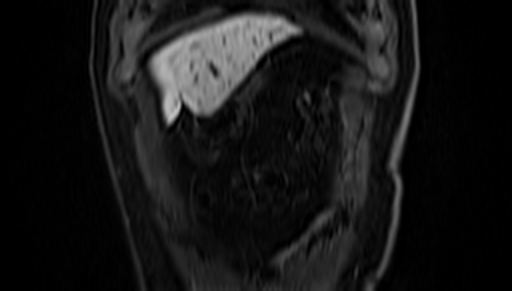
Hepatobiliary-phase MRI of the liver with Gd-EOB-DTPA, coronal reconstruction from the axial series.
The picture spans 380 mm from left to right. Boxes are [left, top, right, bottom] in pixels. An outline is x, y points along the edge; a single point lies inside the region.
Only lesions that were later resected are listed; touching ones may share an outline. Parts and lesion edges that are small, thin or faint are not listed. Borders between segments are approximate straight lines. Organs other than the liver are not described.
Segment II: outline 245,12 282,16 288,24 300,28 301,35 287,35 279,43 273,43 250,68 188,67 210,47 211,24 219,24 229,16 242,16. Segment III is seen at outline 187,68 247,69 247,71 214,112 209,112 207,116 200,116 198,112 193,112 190,106 182,100 180,82 182,73. Segment IV: outline 199,28 209,28 207,39 211,43 204,52 195,57 195,63 188,64 181,73 179,111 171,120 166,120 164,94 152,71 152,57 179,36 187,36 189,32 197,32.
No lesion that was later resected is cut by this slice.